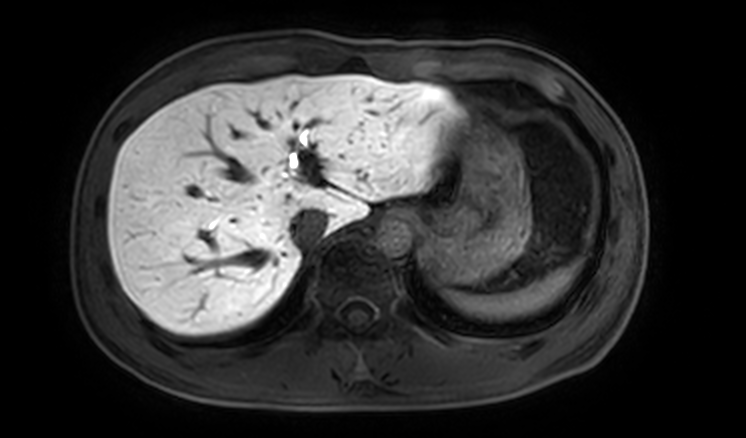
Preoperative liver MRI, hepatobiliary phase (gadoxetate), axial slice.
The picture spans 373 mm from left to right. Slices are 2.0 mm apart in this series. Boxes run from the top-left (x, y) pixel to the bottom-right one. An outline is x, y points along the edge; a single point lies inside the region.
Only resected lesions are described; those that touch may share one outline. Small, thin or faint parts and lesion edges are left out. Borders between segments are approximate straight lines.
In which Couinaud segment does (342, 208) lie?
Segment I.
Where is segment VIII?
Outline 158,110 255,176 262,186 301,208 291,226 299,247 120,279 110,233 114,174 126,140.
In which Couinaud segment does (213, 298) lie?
Segment VII.
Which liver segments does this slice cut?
Segments I, III, IV, VII and VIII.
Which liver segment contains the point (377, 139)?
Segment III.
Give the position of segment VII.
Outline 294,248 301,248 301,263 293,283 281,292 277,303 267,313 221,333 172,335 144,317 122,285 126,278.